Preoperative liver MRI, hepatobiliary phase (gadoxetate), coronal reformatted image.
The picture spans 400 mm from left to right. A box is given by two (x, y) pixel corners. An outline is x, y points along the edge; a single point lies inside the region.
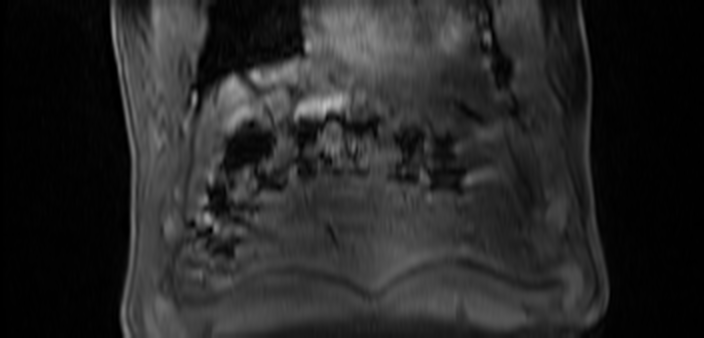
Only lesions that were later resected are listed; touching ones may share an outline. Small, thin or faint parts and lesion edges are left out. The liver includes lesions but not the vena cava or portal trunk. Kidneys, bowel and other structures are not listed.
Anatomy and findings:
- Liver: (322, 102)
No lesion that was later resected is cut by this slice.